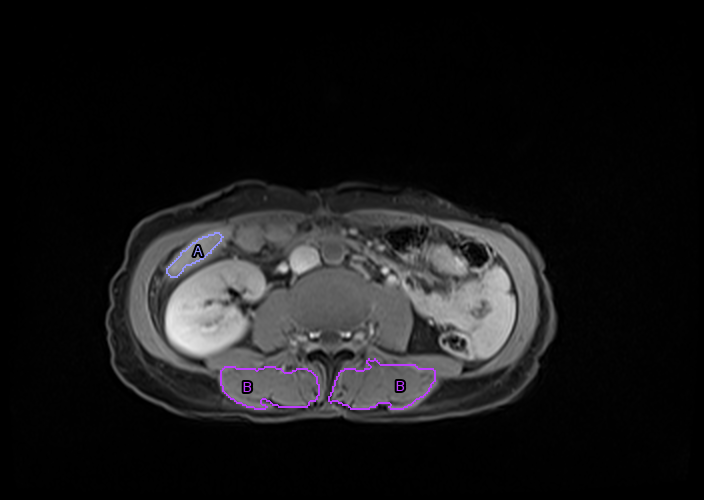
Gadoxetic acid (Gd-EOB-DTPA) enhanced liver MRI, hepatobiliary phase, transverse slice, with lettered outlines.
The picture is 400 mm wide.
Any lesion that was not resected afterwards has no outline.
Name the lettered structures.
A: liver
B: back muscle group (paraspinal)